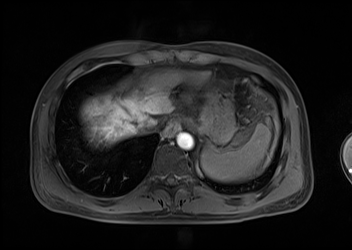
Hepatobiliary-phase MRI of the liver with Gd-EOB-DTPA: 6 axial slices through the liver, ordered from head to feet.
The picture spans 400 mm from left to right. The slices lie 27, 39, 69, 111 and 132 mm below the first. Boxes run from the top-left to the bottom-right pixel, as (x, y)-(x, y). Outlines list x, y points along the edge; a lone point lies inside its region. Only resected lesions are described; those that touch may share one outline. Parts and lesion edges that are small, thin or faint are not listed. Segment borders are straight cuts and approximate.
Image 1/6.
Cuts Couinaud segments II, IV and VIII.
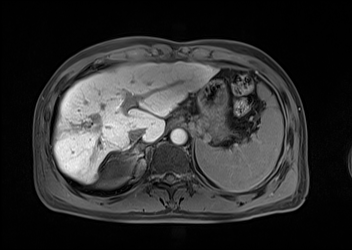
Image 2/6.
Cuts Couinaud segments I, II, IV, VII and VIII. Liver lesion at (91, 112)-(101, 122), located in Couinaud segment VIII, longest diameter 13 mm here, hypointense relative to the liver.
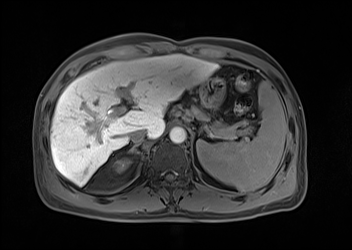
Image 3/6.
Cuts Couinaud segments I, II, IV, VII and VIII.
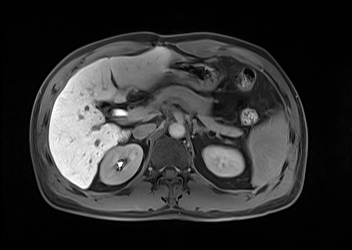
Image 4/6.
Cuts Couinaud segments III, IV, V and VI.
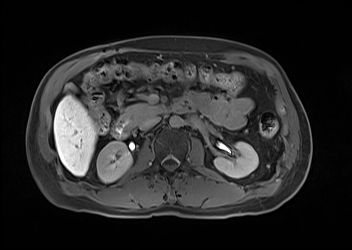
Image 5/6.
Cuts Couinaud segments V and VI.
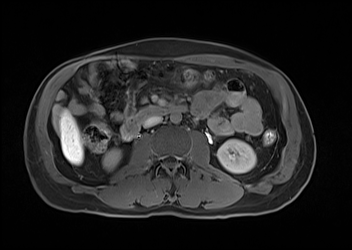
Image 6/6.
Cuts the liver.
Overall: liver lesion in Couinaud segment VIII, up to 13 mm across; later resected.